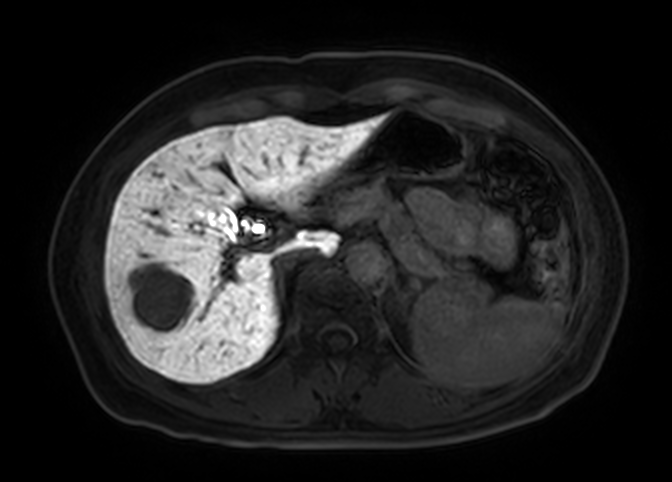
Liver MRI in the hepatobiliary phase after gadoxetic acid, axial slice.
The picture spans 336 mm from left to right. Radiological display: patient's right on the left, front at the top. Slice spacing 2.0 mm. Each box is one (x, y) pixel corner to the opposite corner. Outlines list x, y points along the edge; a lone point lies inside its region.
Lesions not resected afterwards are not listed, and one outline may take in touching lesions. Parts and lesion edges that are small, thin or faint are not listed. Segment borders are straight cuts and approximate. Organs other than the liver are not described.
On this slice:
- Couinaud segment I: outline 302,230 333,232 337,236 335,251 322,253 313,247 294,247 271,259 268,257 270,252 293,240
- Couinaud segment III: outline 274,116 326,128 372,118 381,121 357,149 316,181 295,207 286,207 248,193 228,163 226,128
- Couinaud segment IV: outline 216,126 225,128 227,142 227,161 222,159 217,169 241,192 243,201 239,205 198,209 130,179 142,162 170,142
- Couinaud segment V: outline 130,180 197,208 191,225 217,238 221,256 219,275 223,279 108,303 108,230 118,196 and outline 252,254 265,254 269,258 269,267 267,269 260,269 259,271 250,271 249,273 236,275 238,273 236,271 238,262 244,256 251,256
- Couinaud segment VI: outline 268,268 277,322 273,339 259,359 213,381 180,381 148,367 122,339 110,313 110,304
- Lesion: outline 140,264 165,264 193,286 195,299 179,329 160,333 138,319 128,276; in Couinaud segments V and VI; 38 mm across on this slice; hypointense relative to the liver